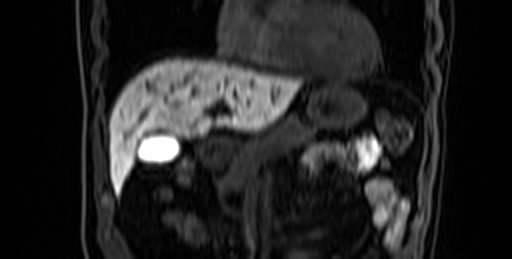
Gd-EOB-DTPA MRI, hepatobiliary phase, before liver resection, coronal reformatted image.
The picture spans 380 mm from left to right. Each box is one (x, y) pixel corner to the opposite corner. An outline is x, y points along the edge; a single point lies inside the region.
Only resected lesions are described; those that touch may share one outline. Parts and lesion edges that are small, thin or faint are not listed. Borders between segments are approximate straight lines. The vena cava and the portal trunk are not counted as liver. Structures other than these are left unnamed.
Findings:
- Liver: outline 172,57 199,57 259,73 280,73 296,77 299,87 283,112 263,128 218,124 232,112 228,102 221,100 203,110 213,122 206,133 179,137 166,128 144,133 116,193 110,172 114,106 139,73
- Hepatic lesion: outline 171,101 178,101 181,108 168,108; located in Couinaud segment IV; longest diameter 9 mm here; hypointense relative to the liver